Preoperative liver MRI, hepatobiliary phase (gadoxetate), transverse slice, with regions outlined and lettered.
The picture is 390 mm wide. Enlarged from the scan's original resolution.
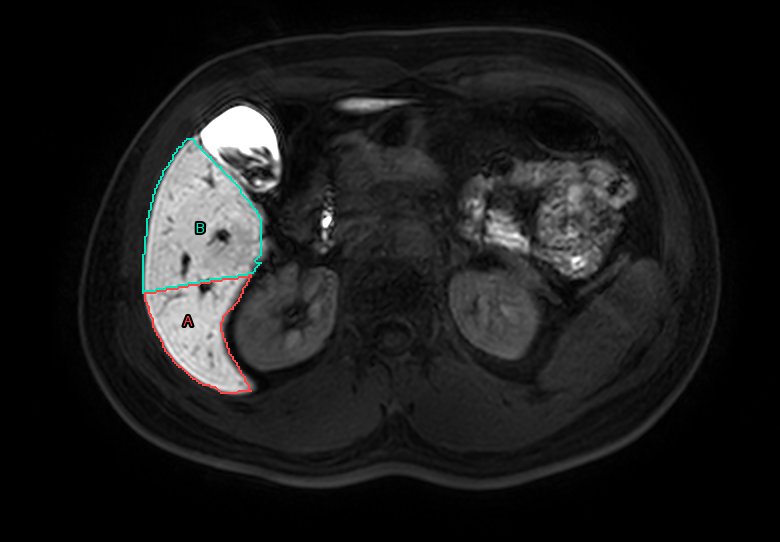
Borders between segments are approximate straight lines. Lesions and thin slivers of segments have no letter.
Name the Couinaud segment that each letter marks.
A: segment VI
B: segment V